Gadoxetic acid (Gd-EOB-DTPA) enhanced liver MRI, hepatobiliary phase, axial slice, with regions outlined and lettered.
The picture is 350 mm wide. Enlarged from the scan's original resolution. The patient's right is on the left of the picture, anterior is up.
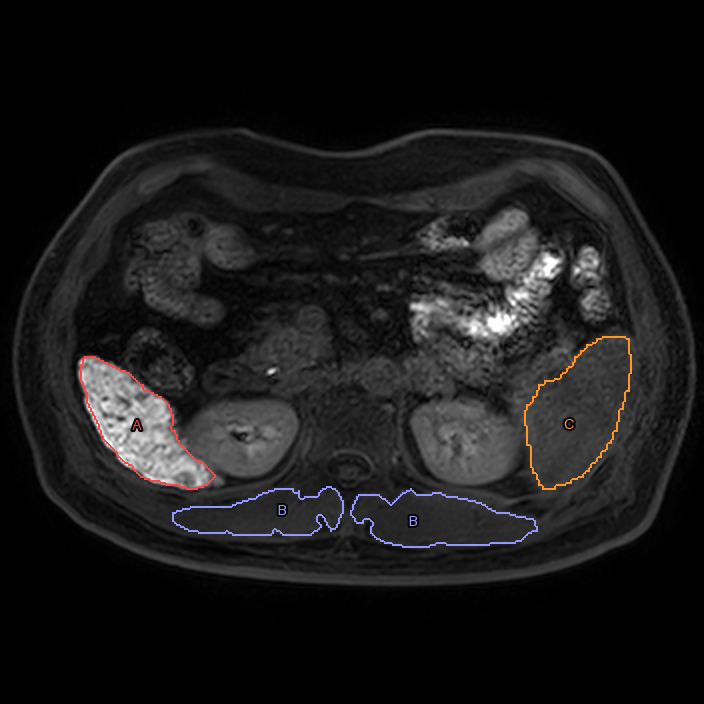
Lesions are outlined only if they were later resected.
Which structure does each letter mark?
A: liver
B: paraspinal muscle group
C: spleen